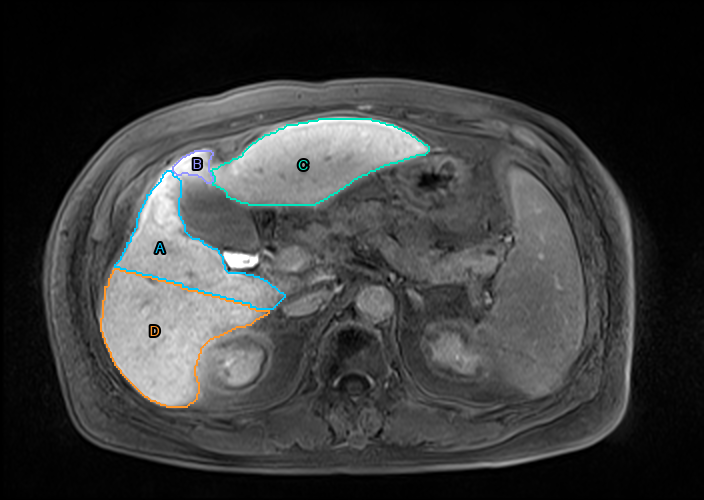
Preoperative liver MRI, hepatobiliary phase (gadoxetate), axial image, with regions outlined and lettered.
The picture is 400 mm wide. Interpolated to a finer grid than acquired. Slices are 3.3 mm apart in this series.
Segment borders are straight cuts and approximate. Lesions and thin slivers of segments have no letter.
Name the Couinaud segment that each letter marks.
A: Couinaud segment V
B: Couinaud segment IV
C: Couinaud segment III
D: Couinaud segment VI